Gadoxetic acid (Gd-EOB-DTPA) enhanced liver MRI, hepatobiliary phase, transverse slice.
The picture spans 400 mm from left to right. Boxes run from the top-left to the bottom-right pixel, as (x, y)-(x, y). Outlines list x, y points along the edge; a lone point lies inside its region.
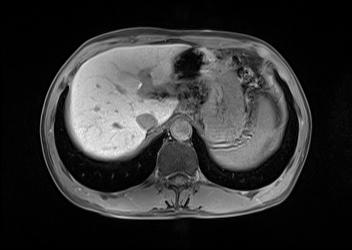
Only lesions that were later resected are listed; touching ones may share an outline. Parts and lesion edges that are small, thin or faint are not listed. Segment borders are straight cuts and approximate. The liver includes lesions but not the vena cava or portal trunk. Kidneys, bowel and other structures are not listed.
The liver lies at (67, 44)-(189, 158). The spleen is seen at outline (261, 100) (266, 100) (272, 108) (273, 130) (272, 135) (266, 140) (260, 155) (256, 160) (248, 164) (232, 165) (222, 163) (214, 156) (214, 154) (238, 150) (253, 135) (255, 128) (257, 127).
This slice passes through no resected lesion.